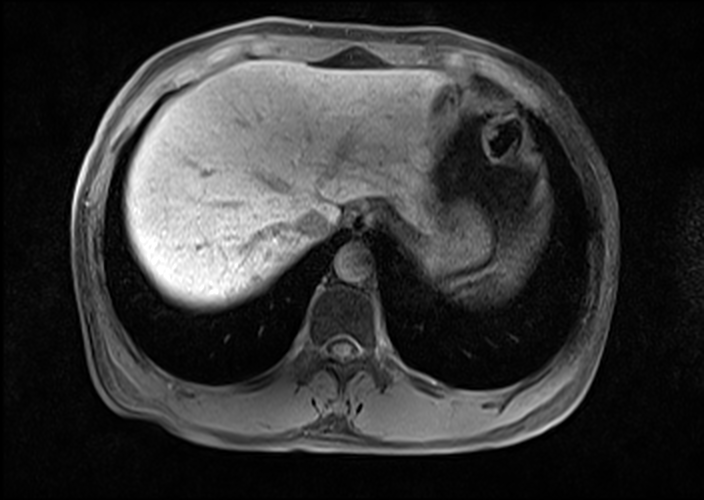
Gd-EOB-DTPA MRI, hepatobiliary phase, before liver resection, axial slice.
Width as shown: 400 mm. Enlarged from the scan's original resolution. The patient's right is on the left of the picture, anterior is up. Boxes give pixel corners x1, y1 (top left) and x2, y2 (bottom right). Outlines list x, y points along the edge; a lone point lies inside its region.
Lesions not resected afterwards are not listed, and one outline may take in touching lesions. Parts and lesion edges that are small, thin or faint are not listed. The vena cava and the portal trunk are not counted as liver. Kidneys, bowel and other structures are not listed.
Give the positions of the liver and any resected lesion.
Liver: x1=126 y1=60 x2=445 y2=303.